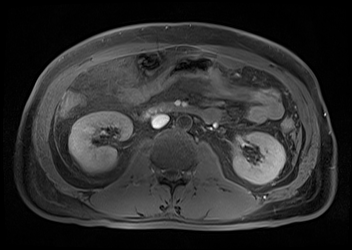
Hepatobiliary-phase MRI of the liver with Gd-EOB-DTPA, axial slice.
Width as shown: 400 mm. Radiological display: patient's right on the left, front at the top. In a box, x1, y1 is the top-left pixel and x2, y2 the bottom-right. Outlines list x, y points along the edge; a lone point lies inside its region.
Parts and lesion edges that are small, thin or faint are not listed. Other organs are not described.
The right paraspinal musculature lies at x1=93 y1=179 x2=169 y2=216. Left paraspinal musculature: x1=174 y1=183 x2=256 y2=219.